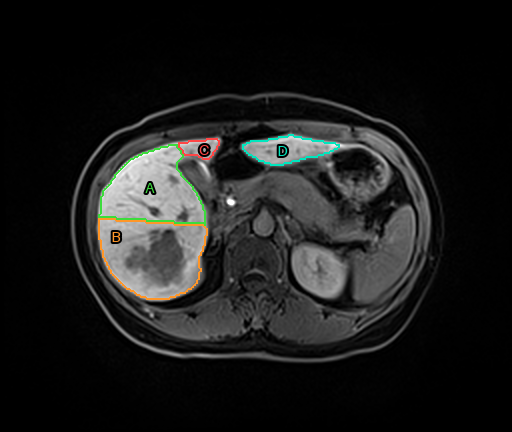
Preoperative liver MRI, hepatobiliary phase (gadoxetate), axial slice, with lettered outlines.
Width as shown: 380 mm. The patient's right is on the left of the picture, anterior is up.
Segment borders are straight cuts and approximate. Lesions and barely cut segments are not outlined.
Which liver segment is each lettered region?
A: segment V (right anterior section, inferior)
B: segment VI (right posterior section, inferior)
C: segment IV (left medial section)
D: segment III (left lateral section, inferior)